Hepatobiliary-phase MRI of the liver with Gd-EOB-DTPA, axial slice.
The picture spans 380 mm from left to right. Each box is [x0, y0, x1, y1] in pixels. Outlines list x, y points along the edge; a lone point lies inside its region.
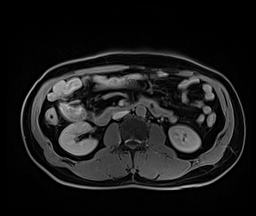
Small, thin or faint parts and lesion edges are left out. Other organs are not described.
{"right paraspinal muscle group": "[75, 154, 130, 179]", "left paraspinal muscle group": "[136, 149, 190, 179]"}